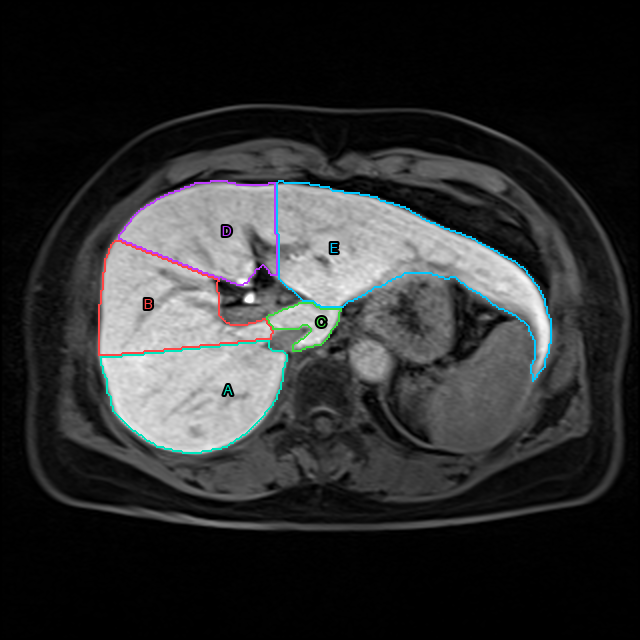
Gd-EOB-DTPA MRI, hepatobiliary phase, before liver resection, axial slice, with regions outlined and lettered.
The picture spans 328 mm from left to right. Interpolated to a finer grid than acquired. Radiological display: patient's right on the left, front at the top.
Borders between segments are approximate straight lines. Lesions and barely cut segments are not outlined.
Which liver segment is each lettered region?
A: Couinaud segment VI
B: Couinaud segment V
C: Couinaud segment I
D: Couinaud segment IV
E: Couinaud segment III